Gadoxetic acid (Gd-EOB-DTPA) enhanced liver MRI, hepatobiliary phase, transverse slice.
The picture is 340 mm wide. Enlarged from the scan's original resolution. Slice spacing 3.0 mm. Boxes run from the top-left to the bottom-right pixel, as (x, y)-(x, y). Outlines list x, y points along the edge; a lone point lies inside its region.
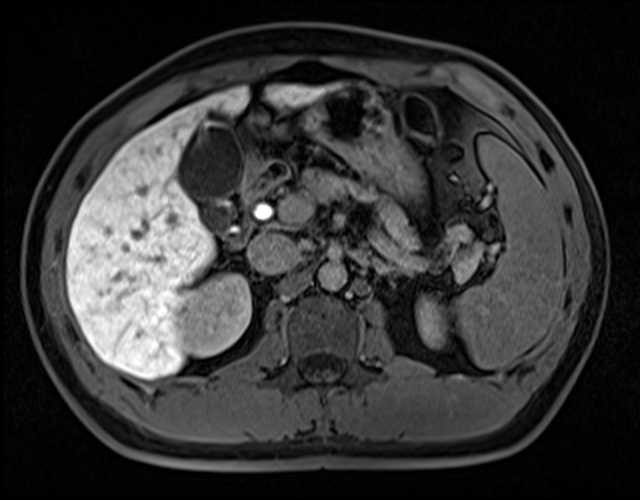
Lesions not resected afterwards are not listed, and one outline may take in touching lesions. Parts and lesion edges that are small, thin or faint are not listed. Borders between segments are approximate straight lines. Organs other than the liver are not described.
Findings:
- Segment III (left lateral section, inferior): (266, 84)-(327, 105)
- Segment IV (left medial section): outline (240, 86) (247, 88) (249, 94) (245, 107) (235, 113) (217, 107) (208, 109) (191, 128) (187, 141) (168, 117) (214, 94)
- Segment V (right anterior section, inferior): (72, 118)-(211, 245)
- Segment VI (right posterior section, inferior): (66, 236)-(211, 377)